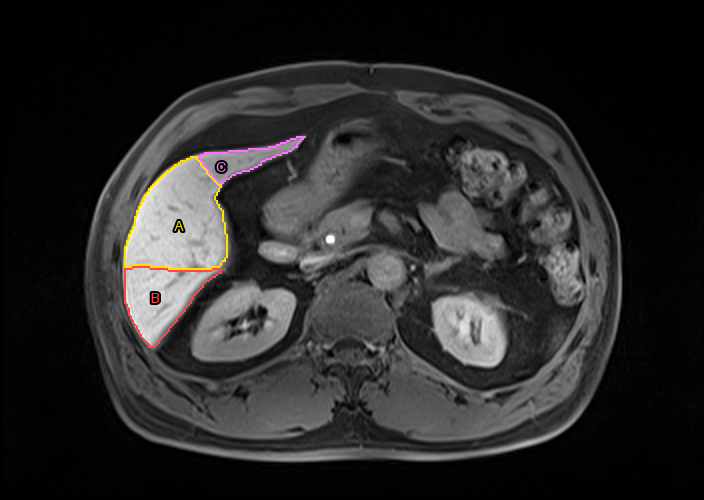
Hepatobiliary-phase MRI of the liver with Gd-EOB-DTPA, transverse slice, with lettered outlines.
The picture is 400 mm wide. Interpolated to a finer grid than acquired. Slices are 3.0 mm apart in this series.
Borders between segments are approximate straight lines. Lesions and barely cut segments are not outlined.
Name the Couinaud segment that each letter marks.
A: S5
B: S6
C: S4